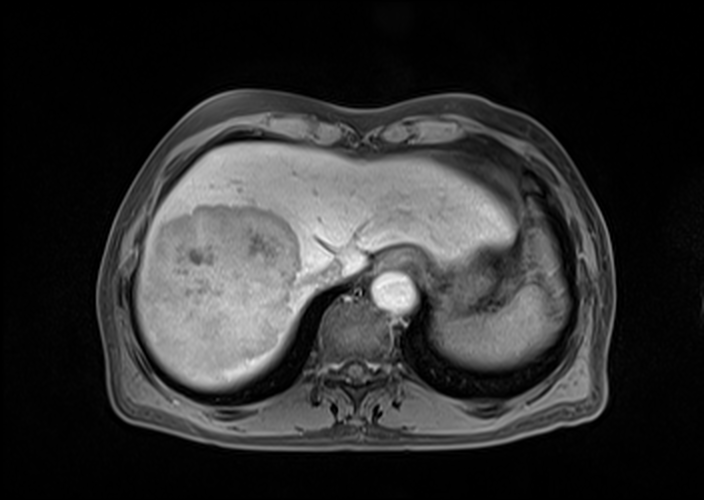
Preoperative liver MRI, hepatobiliary phase (gadoxetate), axial slice.
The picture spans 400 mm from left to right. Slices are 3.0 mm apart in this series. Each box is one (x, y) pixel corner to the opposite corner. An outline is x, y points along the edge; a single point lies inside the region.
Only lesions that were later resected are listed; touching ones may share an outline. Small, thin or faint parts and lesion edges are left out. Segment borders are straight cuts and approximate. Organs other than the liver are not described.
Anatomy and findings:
- Segment I (caudate lobe): (338, 248) to (365, 275)
- Segment II (left lateral section, superior): (354, 160) to (515, 261)
- Segment IV (left medial section): outline 236,144 281,144 327,152 350,162 379,162 353,247 332,251 216,151
- Segment VII (right posterior section, superior): outline 306,282 311,282 313,291 295,314 271,359 257,371 221,387 192,385 174,375 158,359 142,327
- Segment VIII (right anterior section, superior): outline 212,152 227,160 327,246 333,255 311,276 311,281 142,325 138,294 146,238 154,218 182,178
- Hepatic lesion: (142, 204) to (299, 381); in segment VIII with extension into segment VII; 107 mm across on this slice